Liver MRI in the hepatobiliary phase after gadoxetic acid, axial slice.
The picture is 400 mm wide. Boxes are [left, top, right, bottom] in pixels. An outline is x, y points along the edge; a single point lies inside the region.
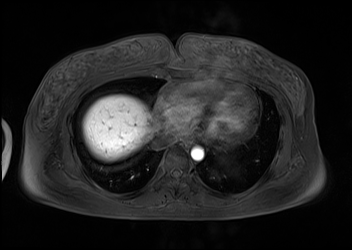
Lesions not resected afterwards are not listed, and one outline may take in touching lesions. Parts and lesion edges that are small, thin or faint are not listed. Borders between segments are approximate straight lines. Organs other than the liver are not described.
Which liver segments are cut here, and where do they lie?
S4 is seen at outline 118,94 133,96 148,107 154,121 153,131 151,133 149,133 111,96. S7 is seen at [90, 147, 139, 161]. S8: outline 108,96 110,96 150,134 149,139 142,146 88,149 82,132 83,118 92,104.